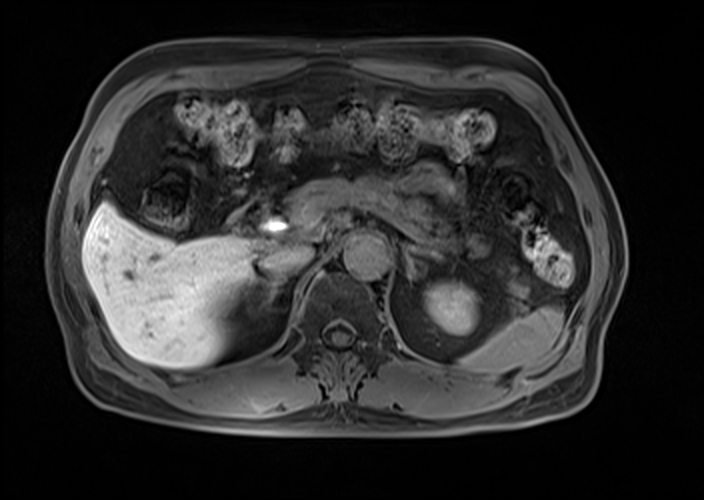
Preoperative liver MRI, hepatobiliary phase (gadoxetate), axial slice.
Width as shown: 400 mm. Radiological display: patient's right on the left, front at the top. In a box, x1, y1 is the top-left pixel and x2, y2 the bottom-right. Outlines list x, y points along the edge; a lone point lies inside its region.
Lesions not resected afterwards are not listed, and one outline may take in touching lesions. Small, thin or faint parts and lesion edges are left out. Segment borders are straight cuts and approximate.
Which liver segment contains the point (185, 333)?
Couinaud segment VI.
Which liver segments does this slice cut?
Couinaud segments V and VI.
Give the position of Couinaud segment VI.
Outline 222,292 231,292 227,307 217,316 223,328 223,347 219,355 201,369 172,369 130,357 110,333 100,307 100,304 135,304.
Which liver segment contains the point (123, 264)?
Couinaud segment V.
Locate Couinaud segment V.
Outline 104,200 109,200 126,222 174,244 202,236 239,236 247,240 249,279 231,291 209,295 135,303 98,303 82,273 82,238 92,212.